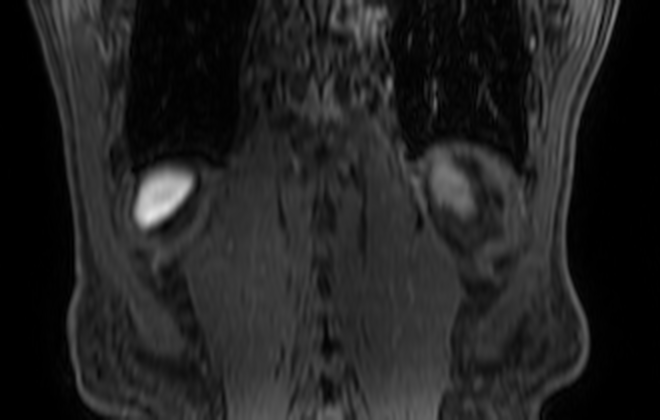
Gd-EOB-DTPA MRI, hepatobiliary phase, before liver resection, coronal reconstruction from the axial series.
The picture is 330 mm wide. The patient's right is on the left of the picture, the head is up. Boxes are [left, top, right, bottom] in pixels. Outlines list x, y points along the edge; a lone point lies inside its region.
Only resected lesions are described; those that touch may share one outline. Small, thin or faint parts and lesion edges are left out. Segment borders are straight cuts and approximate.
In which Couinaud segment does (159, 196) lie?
Segment 6.
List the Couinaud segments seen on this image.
Segment 6.